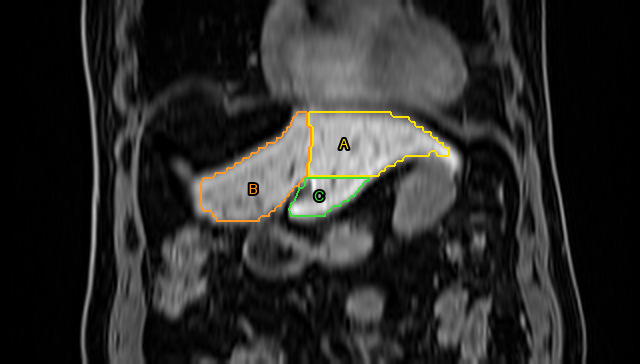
Gd-EOB-DTPA MRI, hepatobiliary phase, before liver resection, coronal reformatted image, with lettered outlines.
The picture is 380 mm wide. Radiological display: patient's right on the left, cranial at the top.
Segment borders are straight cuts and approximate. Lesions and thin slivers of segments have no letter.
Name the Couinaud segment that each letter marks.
A: segment II (left lateral section, superior)
B: segment IV (left medial section)
C: segment III (left lateral section, inferior)